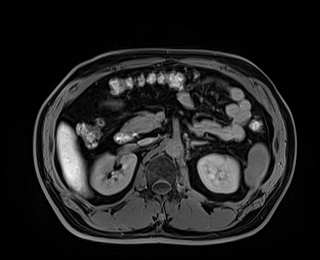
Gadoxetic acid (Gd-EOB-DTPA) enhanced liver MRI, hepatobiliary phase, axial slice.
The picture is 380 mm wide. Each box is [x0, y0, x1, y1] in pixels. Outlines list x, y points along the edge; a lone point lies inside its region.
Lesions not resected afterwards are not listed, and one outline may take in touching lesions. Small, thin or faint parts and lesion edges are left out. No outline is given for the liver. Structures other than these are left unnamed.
{"spleen": "[246, 145, 267, 185]", "right back muscle group (paraspinal)": "[92, 197, 158, 229]", "left back muscle group (paraspinal)": "[166, 198, 234, 229]"}